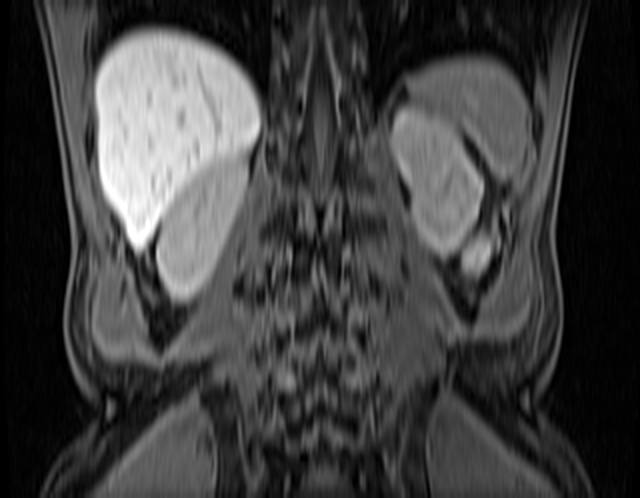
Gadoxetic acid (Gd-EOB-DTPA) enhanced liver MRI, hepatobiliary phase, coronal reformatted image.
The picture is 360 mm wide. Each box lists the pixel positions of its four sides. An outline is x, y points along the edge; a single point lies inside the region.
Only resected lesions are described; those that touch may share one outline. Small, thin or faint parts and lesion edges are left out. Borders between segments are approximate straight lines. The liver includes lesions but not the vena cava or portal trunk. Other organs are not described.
{"liver": "left=90, top=31, right=259, bottom=248", "spleen": "left=408, top=62, right=527, bottom=167"}